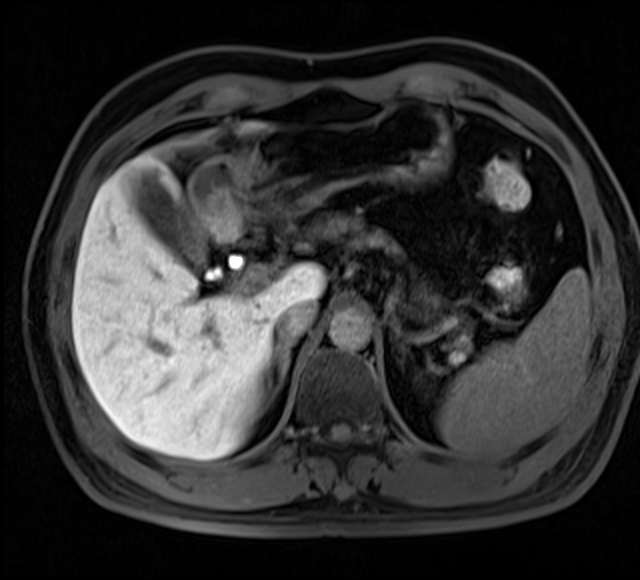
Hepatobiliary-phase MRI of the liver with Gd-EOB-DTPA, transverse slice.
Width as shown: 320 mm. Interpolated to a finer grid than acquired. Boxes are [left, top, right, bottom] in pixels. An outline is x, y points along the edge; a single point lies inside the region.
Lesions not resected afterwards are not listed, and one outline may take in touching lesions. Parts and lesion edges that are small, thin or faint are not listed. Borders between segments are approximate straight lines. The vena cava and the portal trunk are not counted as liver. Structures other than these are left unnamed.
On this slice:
- Liver: outline 142,156 149,156 149,163 133,176 129,203 145,229 197,280 198,300 251,300 302,262 319,266 325,278 315,299 296,303 275,318 269,355 257,376 241,439 229,453 211,459 172,455 130,439 94,395 74,341 74,280 90,208 100,188
- Spleen: outline 574,270 581,270 587,280 589,343 581,379 561,415 543,433 511,449 468,453 450,447 440,427 440,408 448,388 492,350 513,346 538,321 554,290
No lesion that was later resected is cut by this slice.